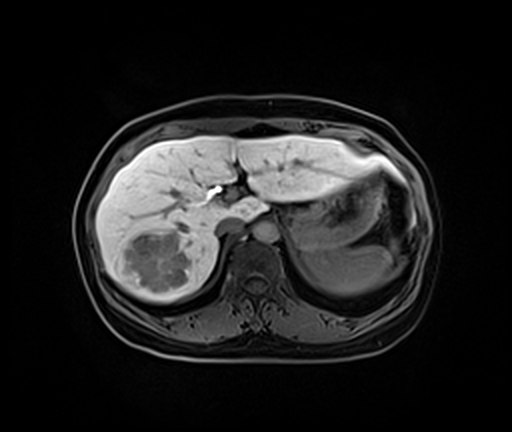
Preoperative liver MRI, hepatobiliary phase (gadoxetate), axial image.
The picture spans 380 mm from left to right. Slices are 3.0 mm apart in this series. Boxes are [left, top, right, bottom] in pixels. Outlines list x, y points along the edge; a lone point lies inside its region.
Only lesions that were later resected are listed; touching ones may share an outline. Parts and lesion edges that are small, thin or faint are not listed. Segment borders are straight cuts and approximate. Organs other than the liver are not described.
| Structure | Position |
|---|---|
| segment I (caudate lobe) | [224, 196, 267, 221] |
| segment III (left lateral section, inferior) | [236, 134, 389, 201] |
| segment IV (left medial section) | outline 196,136 235,138 237,159 231,164 235,179 227,183 206,185 205,189 209,195 172,145 172,140 187,140 |
| segment VII (right posterior section, superior) | [96, 220, 217, 301] |
| segment VIII (right anterior section, superior) | outline 160,142 171,142 223,216 215,227 96,219 98,208 108,193 114,176 142,150 |
| focal liver lesion | [122, 230, 191, 293]; in segment VII; longest diameter 54 mm here; hypointense to the surrounding liver |